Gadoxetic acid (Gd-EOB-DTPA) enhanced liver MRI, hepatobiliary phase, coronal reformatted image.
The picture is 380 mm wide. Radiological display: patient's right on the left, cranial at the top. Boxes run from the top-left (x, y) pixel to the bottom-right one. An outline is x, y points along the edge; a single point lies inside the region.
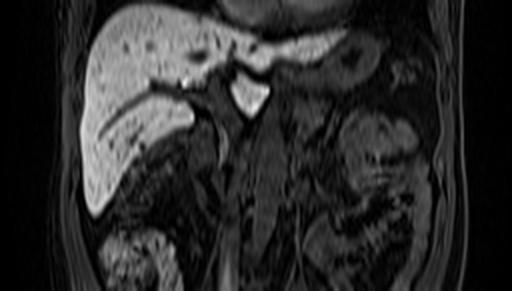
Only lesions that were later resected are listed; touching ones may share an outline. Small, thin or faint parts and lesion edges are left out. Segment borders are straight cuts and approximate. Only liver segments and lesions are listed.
{"segment I (caudate lobe)": "outline 242,65 251,73 253,79 259,85 264,85 267,90 265,99 253,116 243,112 232,95 232,82", "segment II (left lateral section, superior)": "outline 232,32 244,32 246,36 252,36 254,48 257,44 285,44 287,40 311,36 313,32 342,32 343,35 335,43 331,43 327,51 322,52 320,56 235,56", "segment III (left lateral section, inferior)": "outline 238,57 271,57 271,59 264,68 260,68 258,72 253,72 247,64 242,64", "segment IV (left medial section)": "outline 210,20 230,28 233,43 224,60 220,60 218,64 204,64 202,68 202,53 208,43 206,37 210,31", "segment V (right anterior section, inferior)": "outline 86,81 149,81 153,93 186,105 193,114 189,124 181,124 165,136 159,136 127,162 109,195 111,200 105,201 97,213 90,213 84,192 80,126 84,116", "segment VIII (right anterior section, superior)": "outline 134,0 161,0 163,4 182,8 193,16 209,20 209,31 205,37 207,43 201,53 201,71 198,76 180,76 178,80 86,80 90,49 98,33 119,8 132,4", "hepatic lesion": "outline 143,141 145,142 145,144 147,146 147,148 146,149 139,149 138,148 138,146 140,146 142,144 142,142; lying in segment V; 7 mm across on this slice; darker than the surrounding parenchyma"}